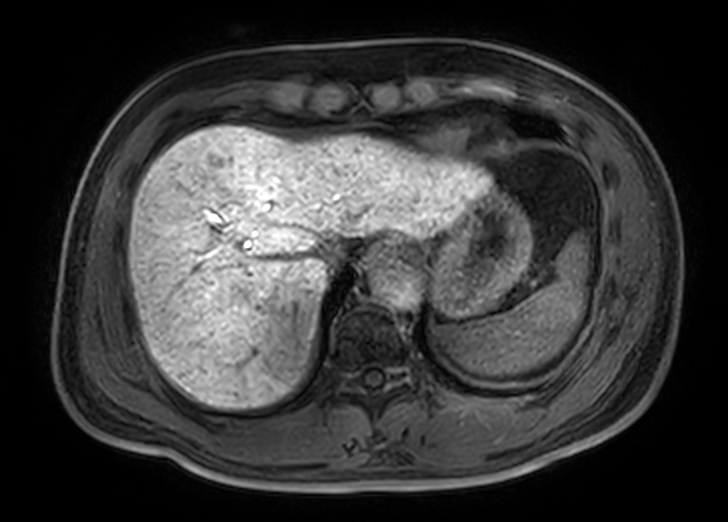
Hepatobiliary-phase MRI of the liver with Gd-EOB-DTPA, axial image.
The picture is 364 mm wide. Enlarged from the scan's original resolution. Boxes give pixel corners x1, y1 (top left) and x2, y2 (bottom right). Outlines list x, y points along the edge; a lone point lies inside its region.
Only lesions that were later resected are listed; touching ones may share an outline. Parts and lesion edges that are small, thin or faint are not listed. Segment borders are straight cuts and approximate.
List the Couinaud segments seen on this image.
Segments 2, 4, 7 and 8.
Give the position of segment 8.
Outline 166,152 315,236 313,245 305,255 132,271 130,230 134,202 150,168.
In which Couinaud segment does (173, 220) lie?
Segment 8.
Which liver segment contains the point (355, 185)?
Segment 2.
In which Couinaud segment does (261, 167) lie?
Segment 4.